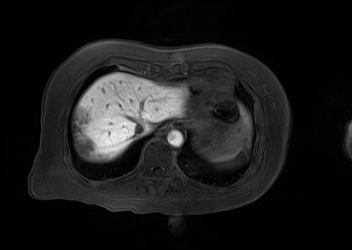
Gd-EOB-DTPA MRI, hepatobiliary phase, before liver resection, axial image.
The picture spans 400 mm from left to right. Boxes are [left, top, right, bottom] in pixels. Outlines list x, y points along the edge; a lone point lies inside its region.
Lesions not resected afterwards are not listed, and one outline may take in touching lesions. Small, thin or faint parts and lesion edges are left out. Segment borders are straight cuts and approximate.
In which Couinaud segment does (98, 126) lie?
Segment 8.
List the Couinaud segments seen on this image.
Segments 1, 2, 4, 7 and 8.
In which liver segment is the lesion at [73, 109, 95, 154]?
Segment 8.
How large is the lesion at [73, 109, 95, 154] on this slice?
About 52 mm.